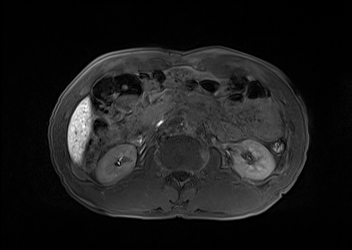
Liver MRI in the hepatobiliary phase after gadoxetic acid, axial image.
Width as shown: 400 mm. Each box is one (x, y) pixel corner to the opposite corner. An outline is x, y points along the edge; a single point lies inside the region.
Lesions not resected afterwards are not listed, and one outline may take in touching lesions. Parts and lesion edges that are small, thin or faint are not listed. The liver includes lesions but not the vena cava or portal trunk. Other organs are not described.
The liver lies at (67, 96) to (91, 164). The right paraspinal muscle group occupies (105, 178) to (176, 211). The left paraspinal muscle group is seen at (182, 182) to (256, 212).